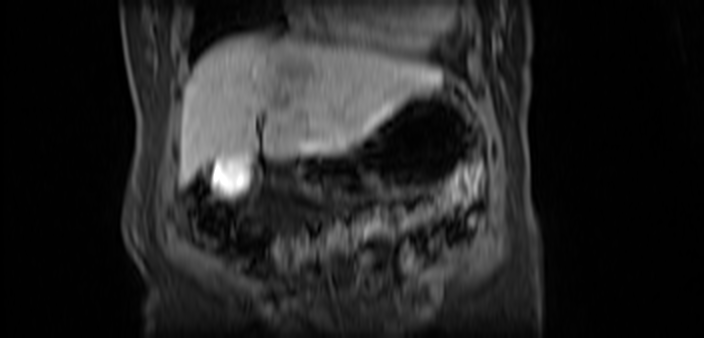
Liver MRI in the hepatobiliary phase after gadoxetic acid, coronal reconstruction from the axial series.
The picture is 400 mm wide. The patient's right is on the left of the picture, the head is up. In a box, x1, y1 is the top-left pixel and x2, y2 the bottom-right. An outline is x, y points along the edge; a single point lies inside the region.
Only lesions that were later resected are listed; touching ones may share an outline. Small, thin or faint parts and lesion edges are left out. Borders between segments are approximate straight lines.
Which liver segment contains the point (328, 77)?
Couinaud segment II.
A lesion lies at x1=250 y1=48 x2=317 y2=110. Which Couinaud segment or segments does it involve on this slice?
Couinaud segment IV, partly also Couinaud segment II.
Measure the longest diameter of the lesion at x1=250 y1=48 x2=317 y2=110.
About 40 mm.
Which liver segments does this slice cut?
Couinaud segments II, III and IV.
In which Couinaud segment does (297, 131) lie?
Couinaud segment III.
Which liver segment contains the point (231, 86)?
Couinaud segment IV.
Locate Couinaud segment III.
Outline 285,105 399,106 399,109 393,110 389,120 383,120 364,142 356,142 339,157 283,157 277,163 274,157 264,157 262,133.
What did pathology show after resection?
Hepatocellular carcinoma.